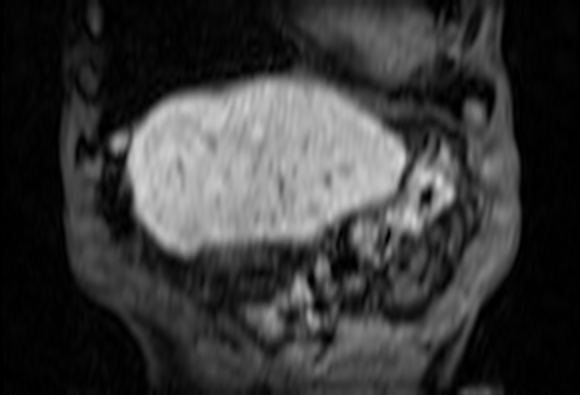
Hepatobiliary-phase MRI of the liver with Gd-EOB-DTPA, coronal reformatted image.
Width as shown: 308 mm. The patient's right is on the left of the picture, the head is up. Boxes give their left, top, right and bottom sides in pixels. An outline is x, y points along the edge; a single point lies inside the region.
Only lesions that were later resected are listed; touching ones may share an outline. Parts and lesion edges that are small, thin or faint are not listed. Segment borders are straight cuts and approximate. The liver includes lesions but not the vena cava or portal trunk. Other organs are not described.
The liver occupies outline (259, 79) (326, 86) (386, 125) (403, 153) (397, 182) (380, 203) (343, 210) (312, 236) (199, 243) (190, 256) (177, 256) (136, 209) (128, 169) (134, 133) (165, 99) (234, 92) (237, 86) (256, 86).
No resected lesion lies on this slice.